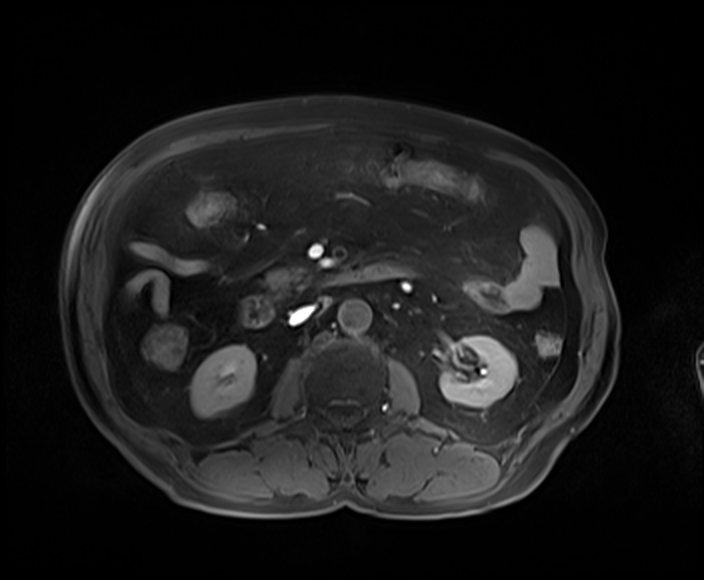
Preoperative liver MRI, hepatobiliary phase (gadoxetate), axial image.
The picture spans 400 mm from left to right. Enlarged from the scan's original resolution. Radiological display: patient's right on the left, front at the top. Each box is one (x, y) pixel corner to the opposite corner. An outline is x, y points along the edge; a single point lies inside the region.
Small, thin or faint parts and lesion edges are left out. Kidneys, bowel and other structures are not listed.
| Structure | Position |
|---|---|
| right paraspinal musculature | outline 276,438 301,442 304,446 327,446 335,454 339,469 329,480 325,499 284,495 279,491 273,497 248,497 218,489 204,479 202,466 208,458 230,452 253,454 260,442 |
| left paraspinal musculature | outline 398,436 412,440 427,438 444,448 469,446 476,452 483,450 497,460 499,477 489,489 477,495 439,501 374,497 368,489 370,482 362,477 358,467 360,448 372,442 387,444 |